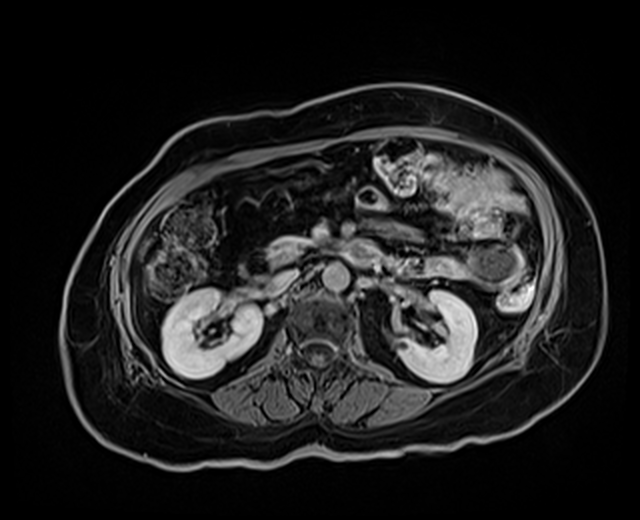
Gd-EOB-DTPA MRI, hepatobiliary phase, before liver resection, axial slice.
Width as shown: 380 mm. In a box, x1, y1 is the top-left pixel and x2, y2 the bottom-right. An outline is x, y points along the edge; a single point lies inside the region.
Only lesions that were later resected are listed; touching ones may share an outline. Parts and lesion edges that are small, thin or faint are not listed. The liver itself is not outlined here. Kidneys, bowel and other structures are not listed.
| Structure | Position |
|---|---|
| right paraspinal muscle group | outline 268,378 281,380 286,384 290,378 301,378 309,382 309,401 297,410 295,419 268,419 263,425 250,423 234,419 214,405 212,392 220,388 255,390 |
| left paraspinal muscle group | outline 332,380 371,380 394,388 425,390 429,401 419,413 401,421 368,427 366,416 360,415 355,421 340,425 330,419 330,406 324,401 324,390 |